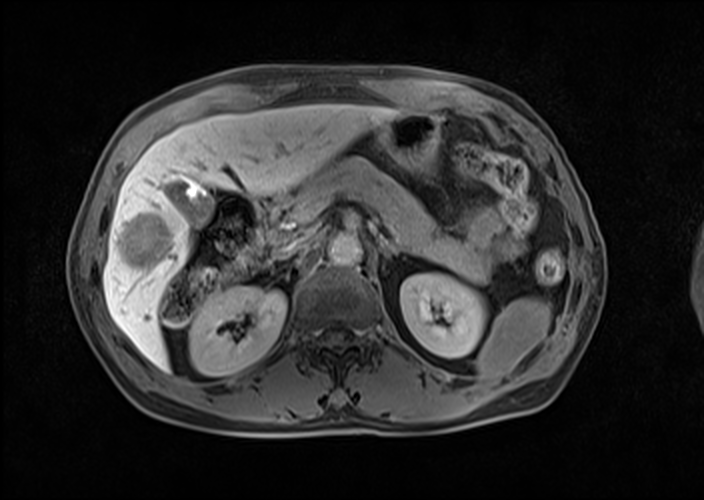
Gd-EOB-DTPA MRI, hepatobiliary phase, before liver resection, transverse slice.
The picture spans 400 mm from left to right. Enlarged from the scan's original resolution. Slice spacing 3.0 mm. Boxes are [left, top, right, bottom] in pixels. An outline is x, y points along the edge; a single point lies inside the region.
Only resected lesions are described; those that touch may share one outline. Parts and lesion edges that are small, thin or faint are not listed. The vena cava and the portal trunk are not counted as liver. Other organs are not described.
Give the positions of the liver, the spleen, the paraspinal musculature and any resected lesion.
Liver: outline 312,104 383,106 399,113 385,125 364,131 289,191 250,195 237,171 231,176 235,187 229,191 183,171 166,171 157,178 175,211 189,224 185,263 169,280 157,306 157,325 171,366 169,373 162,371 122,333 106,305 108,234 124,180 158,138 184,124. The spleen is seen at outline 522,300 537,300 547,306 549,323 545,333 515,360 511,369 484,369 482,350 492,328 496,327 500,316. Right paraspinal musculature: outline 286,358 304,378 310,372 321,372 327,378 329,387 315,400 315,415 254,417 230,413 212,403 212,396 216,394 255,390 260,378. Left paraspinal musculature: outline 382,356 397,360 422,384 429,380 457,392 457,407 433,417 362,413 358,409 360,394 357,391 350,393 344,387 344,380 350,370 368,376 373,374. The hepatic lesion occupies outline 140,212 153,212 167,224 171,232 171,247 157,263 132,267 120,255 118,236 122,228, 34 mm across on this slice, darker than the surrounding parenchyma.